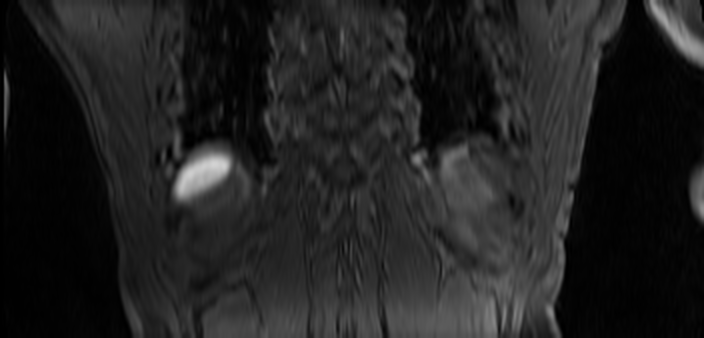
Liver MRI in the hepatobiliary phase after gadoxetic acid, coronal reformat.
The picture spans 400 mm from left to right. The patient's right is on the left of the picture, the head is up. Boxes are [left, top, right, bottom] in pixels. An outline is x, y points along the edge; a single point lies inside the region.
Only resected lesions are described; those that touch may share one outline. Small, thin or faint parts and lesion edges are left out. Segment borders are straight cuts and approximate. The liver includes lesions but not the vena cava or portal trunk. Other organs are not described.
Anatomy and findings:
- Liver: [174, 153, 229, 200]